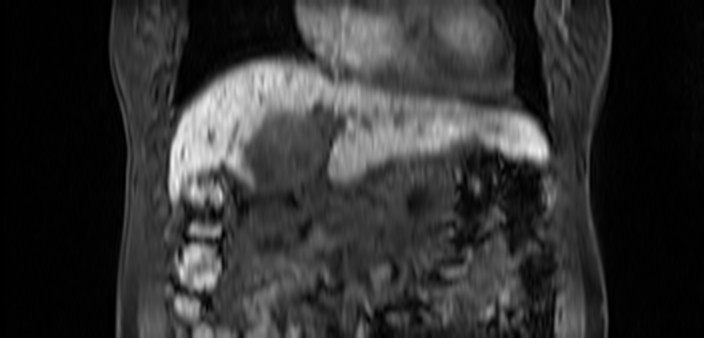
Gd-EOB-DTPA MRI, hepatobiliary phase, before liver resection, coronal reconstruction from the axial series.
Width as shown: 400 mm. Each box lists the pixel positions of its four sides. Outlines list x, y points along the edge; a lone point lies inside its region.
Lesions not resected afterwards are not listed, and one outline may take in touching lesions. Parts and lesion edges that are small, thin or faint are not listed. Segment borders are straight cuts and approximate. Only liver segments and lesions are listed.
Couinaud segment II lies at outline (338, 85) (373, 85) (375, 90) (394, 90) (397, 95) (432, 95) (435, 100) (462, 100) (465, 106) (478, 106) (481, 111) (510, 111) (513, 116) (532, 116) (533, 120) (346, 120) (344, 115) (336, 114). Couinaud segment III is seen at outline (345, 121) (536, 121) (547, 138) (549, 162) (501, 152) (482, 136) (461, 136) (438, 152) (403, 152) (371, 163) (354, 179) (333, 179) (326, 154). Couinaud segment IV: outline (261, 58) (304, 63) (337, 85) (335, 110) (315, 110) (309, 117) (331, 148) (325, 154) (325, 168) (306, 184) (289, 184) (283, 194) (240, 194) (246, 180) (232, 172) (232, 143) (260, 130). Couinaud segment V lies at outline (181, 121) (259, 121) (259, 130) (249, 131) (238, 142) (231, 143) (231, 168) (219, 163) (206, 173) (197, 173) (194, 179) (184, 179) (177, 194) (170, 194) (170, 154). Couinaud segment VIII lies at outline (243, 63) (259, 63) (259, 120) (182, 120) (192, 101) (202, 95) (208, 85) (223, 74) (240, 69). The hepatic lesion is seen at outline (263, 106) (300, 106) (319, 128) (323, 141) (329, 143) (329, 167) (306, 184) (289, 184) (283, 194) (240, 194) (250, 180) (244, 178) (242, 165) (236, 162) (238, 143) (252, 135), located in Couinaud segment IV, measuring 60 mm on this slice, darker than the surrounding parenchyma.